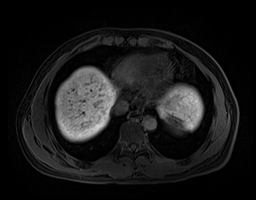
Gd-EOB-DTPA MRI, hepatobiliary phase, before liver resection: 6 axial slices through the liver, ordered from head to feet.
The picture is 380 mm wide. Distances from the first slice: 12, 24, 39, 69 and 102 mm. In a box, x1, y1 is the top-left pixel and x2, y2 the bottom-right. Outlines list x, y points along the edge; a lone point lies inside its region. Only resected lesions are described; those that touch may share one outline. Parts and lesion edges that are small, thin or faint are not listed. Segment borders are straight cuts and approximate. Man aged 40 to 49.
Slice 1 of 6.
Seen here: S2, S4, S7 and S8.
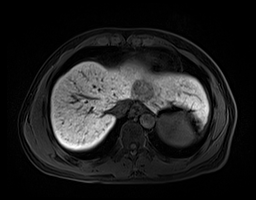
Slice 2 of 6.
Seen here: S2, S4, S7 and S8. Liver lesion at x1=131 y1=79 x2=153 y2=101, lying in S2, 36 mm across on this slice, hypointense to the surrounding liver.
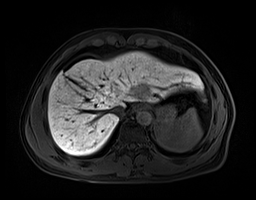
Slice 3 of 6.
Seen here: S2, S4, S7 and S8. Liver lesion at x1=130 y1=83 x2=150 y2=97, lying in S2, 32 mm across on this slice, hypointense to the surrounding liver.
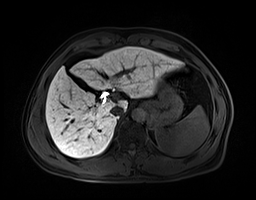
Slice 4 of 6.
Seen here: S1, S3, S4, S5 and S6.
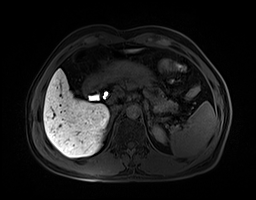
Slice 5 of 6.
Seen here: S5 and S6.
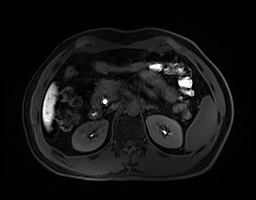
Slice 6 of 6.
Seen here: the liver.
Impression: liver lesion in S2, up to 38 mm across; later resected. Pathology after resection: hepatocellular carcinoma. Pathology of the surrounding liver: fibrosis or cirrhosis.